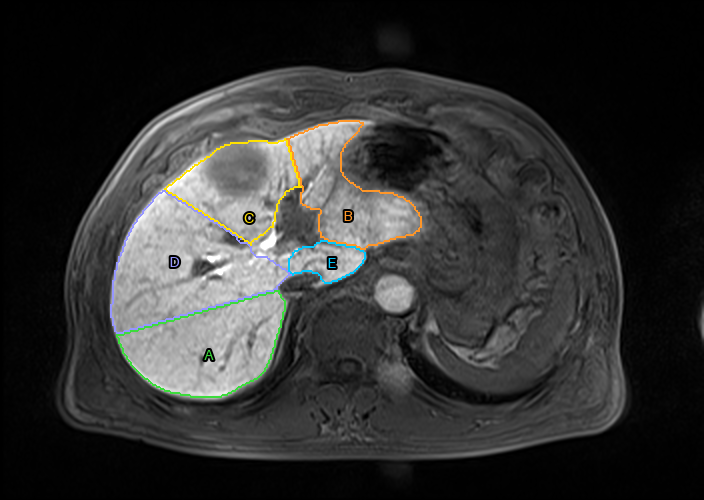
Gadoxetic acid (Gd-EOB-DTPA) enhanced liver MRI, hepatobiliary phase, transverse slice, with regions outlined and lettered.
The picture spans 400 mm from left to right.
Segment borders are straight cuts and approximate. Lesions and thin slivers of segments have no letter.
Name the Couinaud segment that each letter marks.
A: S7
B: S2
C: S4
D: S8
E: S1